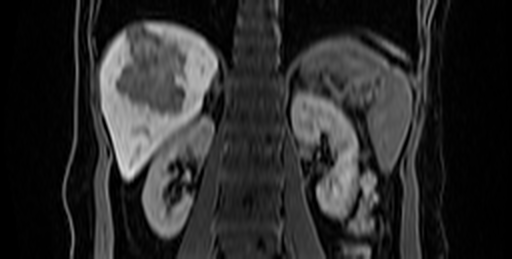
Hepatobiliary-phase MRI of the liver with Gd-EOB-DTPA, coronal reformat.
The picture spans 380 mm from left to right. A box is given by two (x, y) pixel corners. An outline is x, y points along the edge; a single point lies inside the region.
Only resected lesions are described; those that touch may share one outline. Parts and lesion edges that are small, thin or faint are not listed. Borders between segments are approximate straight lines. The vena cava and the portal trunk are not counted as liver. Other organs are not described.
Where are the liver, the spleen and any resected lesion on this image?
The liver occupies outline (145, 20) (158, 20) (160, 24) (178, 24) (188, 32) (196, 32) (213, 49) (217, 67) (211, 74) (195, 116) (191, 116) (179, 128) (175, 128) (168, 137) (164, 137) (132, 177) (123, 177) (102, 108) (100, 74) (104, 57) (112, 41) (124, 31) (127, 24) (143, 24). Spleen: outline (331, 40) (356, 40) (381, 57) (389, 69) (404, 73) (411, 86) (403, 140) (390, 169) (382, 168) (370, 132) (378, 82) (339, 76) (344, 69) (338, 67) (336, 53) (314, 51). The focal liver lesion is seen at outline (127, 24) (146, 24) (181, 45) (185, 63) (183, 79) (177, 83) (195, 102) (187, 106) (187, 112) (150, 116) (148, 108) (130, 108) (116, 95) (114, 86) (122, 65) (130, 63) (124, 43), in segments VI and VII, measuring 79 mm on this slice, hypointense to the surrounding liver.